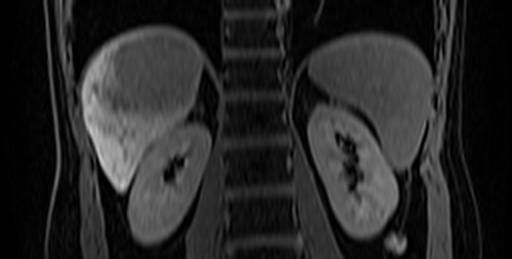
Hepatobiliary-phase MRI of the liver with Gd-EOB-DTPA, coronal reconstruction from the axial series.
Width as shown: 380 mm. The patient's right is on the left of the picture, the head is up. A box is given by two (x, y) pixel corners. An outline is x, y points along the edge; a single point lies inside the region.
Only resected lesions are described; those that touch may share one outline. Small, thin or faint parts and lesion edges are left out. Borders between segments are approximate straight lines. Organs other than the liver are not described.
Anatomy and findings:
- Couinaud segment VI: outline (84, 109) (187, 109) (187, 112) (183, 120) (179, 120) (173, 128) (169, 128) (166, 133) (162, 133) (145, 146) (125, 189) (116, 189) (98, 156) (92, 134) (84, 120)
- Couinaud segment VII: outline (139, 28) (170, 28) (195, 45) (203, 61) (203, 75) (197, 78) (201, 86) (197, 99) (191, 100) (187, 108) (84, 108) (82, 90) (94, 57) (117, 36) (137, 32)
- Hepatic lesion: outline (149, 32) (168, 32) (195, 45) (203, 61) (203, 75) (197, 78) (199, 95) (175, 112) (118, 116) (110, 112) (110, 104) (104, 104) (102, 94) (110, 90) (100, 83) (108, 79) (100, 74) (110, 67) (119, 40); lying in Couinaud segment VII; measuring 81 mm on this slice; hypointense to the surrounding liver